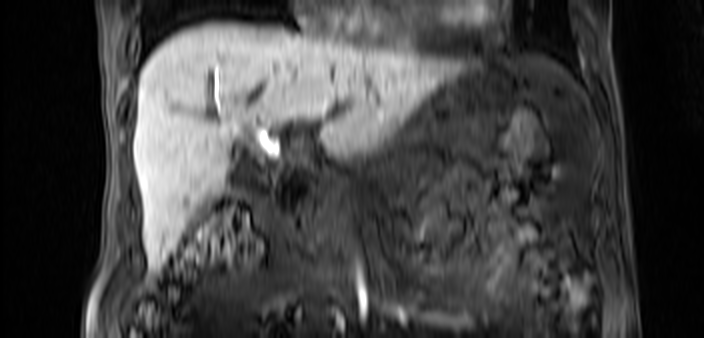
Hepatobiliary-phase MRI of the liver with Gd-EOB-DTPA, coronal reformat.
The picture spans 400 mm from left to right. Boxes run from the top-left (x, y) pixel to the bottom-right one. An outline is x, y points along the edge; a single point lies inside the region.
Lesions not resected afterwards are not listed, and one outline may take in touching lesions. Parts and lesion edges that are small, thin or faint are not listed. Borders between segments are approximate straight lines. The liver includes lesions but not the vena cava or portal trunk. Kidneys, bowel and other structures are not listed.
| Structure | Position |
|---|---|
| liver | outline 201,21 282,26 295,37 355,53 415,48 423,58 460,63 463,72 445,78 440,89 411,110 396,136 357,152 348,163 326,151 320,135 324,115 301,115 274,131 235,131 225,188 193,207 173,252 160,268 149,268 132,157 138,75 157,42 |
No lesion that was later resected is cut by this slice.